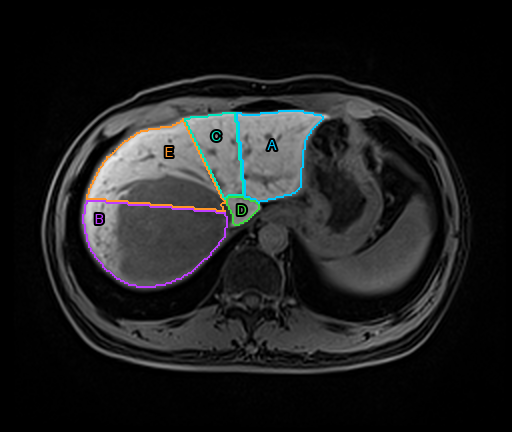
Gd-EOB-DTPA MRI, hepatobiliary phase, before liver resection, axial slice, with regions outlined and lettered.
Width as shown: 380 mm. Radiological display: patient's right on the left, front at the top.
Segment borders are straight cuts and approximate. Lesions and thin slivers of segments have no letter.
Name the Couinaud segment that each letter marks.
A: segment II
B: segment VII
C: segment IV
D: segment I
E: segment VIII